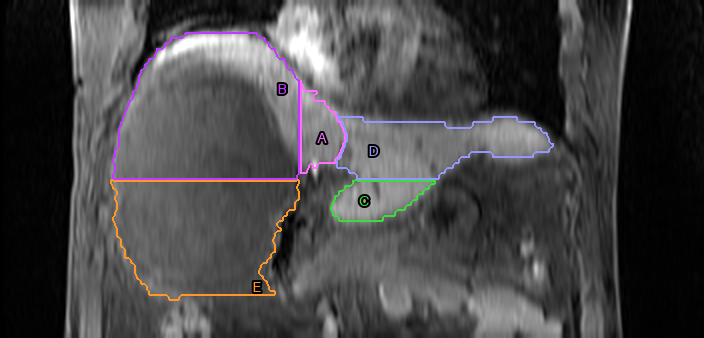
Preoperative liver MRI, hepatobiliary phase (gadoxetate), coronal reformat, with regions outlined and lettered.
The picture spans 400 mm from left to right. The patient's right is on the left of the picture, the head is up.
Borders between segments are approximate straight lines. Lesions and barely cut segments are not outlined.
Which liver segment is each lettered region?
A: segment IV (left medial section)
B: segment VIII (right anterior section, superior)
C: segment III (left lateral section, inferior)
D: segment II (left lateral section, superior)
E: segment V (right anterior section, inferior)